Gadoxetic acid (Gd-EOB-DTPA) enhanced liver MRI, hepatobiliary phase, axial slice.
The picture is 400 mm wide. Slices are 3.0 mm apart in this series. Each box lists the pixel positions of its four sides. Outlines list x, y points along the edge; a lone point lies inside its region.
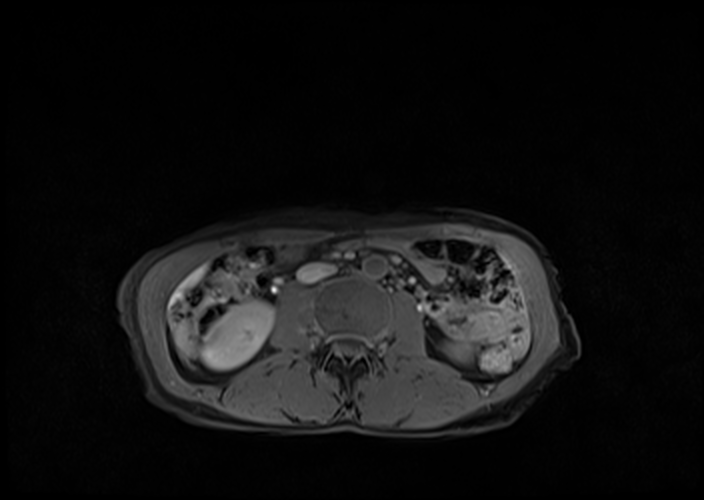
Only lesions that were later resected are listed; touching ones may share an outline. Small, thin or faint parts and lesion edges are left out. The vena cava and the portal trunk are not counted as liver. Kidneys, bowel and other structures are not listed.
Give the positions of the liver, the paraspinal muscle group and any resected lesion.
Liver: outline (202, 264) (205, 264) (205, 273) (199, 278) (199, 281) (197, 283) (194, 283) (193, 285) (188, 285) (187, 286) (187, 289) (185, 290) (185, 293) (183, 294) (183, 297) (176, 297) (175, 298) (175, 301) (169, 306) (169, 313) (168, 313) (168, 302) (170, 301) (170, 296) (176, 291) (176, 288) (196, 268) (199, 268). The right paraspinal muscle group lies at left=222, top=366, right=337, bottom=421. Left paraspinal muscle group: left=356, top=374, right=475, bottom=423.